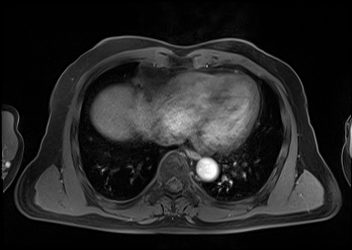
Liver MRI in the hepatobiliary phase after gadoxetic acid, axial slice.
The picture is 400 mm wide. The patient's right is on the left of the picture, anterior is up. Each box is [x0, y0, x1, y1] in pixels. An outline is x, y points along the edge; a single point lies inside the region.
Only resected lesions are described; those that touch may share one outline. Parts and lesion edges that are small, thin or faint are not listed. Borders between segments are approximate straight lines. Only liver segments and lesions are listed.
Couinaud segment IV lies at outline 116,86 127,88 131,94 143,106 146,115 145,123 144,123 141,120 141,119 111,87 115,87. Couinaud segment VIII lies at outline 108,88 111,88 140,119 144,124 143,130 130,133 124,140 110,139 101,135 96,130 90,118 91,105 97,95.
No lesion that was later resected is cut by this slice.